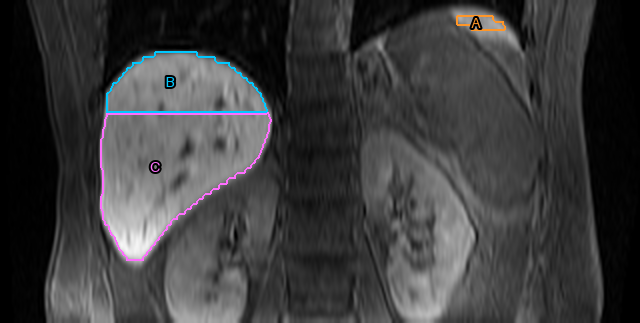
Liver MRI in the hepatobiliary phase after gadoxetic acid, coronal reconstruction from the axial series, with lettered outlines.
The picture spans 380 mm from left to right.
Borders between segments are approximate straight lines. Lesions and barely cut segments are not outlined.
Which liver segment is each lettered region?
A: S2
B: S7
C: S6